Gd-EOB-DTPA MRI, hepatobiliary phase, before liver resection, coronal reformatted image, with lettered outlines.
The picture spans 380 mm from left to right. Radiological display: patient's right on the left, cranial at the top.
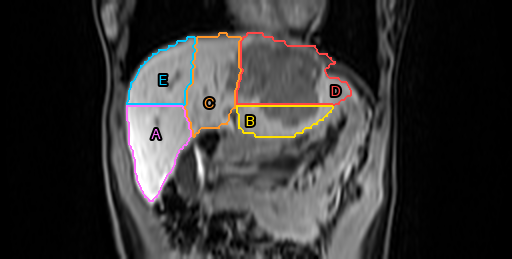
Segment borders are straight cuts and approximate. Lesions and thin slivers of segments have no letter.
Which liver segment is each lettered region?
A: segment V (right anterior section, inferior)
B: segment III (left lateral section, inferior)
C: segment IV (left medial section)
D: segment II (left lateral section, superior)
E: segment VIII (right anterior section, superior)